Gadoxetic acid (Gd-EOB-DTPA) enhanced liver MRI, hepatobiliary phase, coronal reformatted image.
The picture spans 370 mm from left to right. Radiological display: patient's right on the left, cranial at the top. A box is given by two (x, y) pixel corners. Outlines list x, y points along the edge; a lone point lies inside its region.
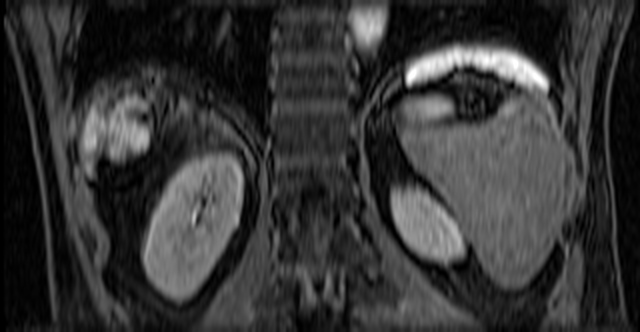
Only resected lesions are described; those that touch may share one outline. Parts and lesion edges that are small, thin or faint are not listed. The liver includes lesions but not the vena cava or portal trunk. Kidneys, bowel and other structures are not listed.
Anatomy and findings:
- Liver: outline (455, 47) (496, 47) (511, 57) (522, 57) (528, 67) (536, 67) (539, 73) (543, 73) (539, 81) (545, 86) (529, 87) (530, 77) (501, 77) (499, 72) (485, 72) (482, 66) (451, 66) (448, 72) (438, 72) (436, 77) (406, 76) (415, 62) (434, 57) (437, 52) (452, 52)
- Spleen: outline (517, 104) (547, 105) (559, 141) (563, 175) (553, 203) (553, 237) (519, 289) (506, 289) (480, 263) (450, 203) (428, 175) (420, 175) (416, 162) (408, 159) (404, 136) (407, 130) (490, 125) (501, 114) (510, 114)
No lesion that was later resected is cut by this slice.